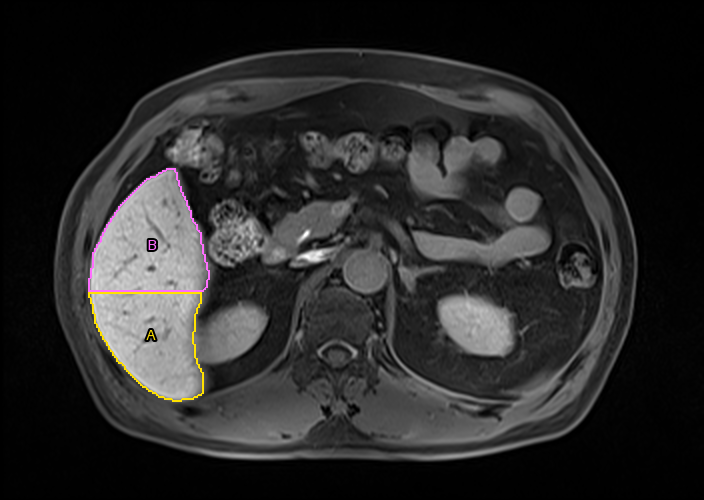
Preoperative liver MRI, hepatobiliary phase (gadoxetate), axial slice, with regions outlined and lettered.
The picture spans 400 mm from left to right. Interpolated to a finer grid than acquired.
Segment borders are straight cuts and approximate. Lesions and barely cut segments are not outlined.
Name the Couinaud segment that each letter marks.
A: segment VI
B: segment V